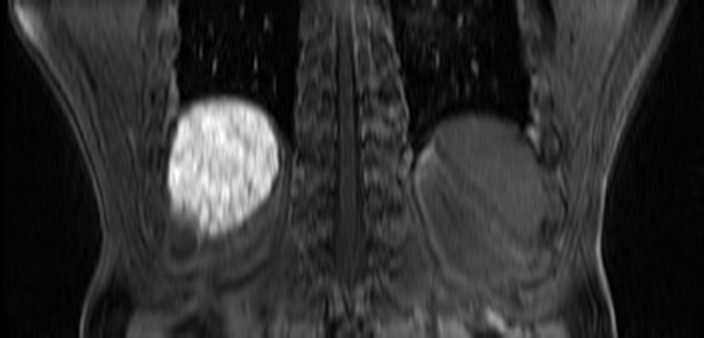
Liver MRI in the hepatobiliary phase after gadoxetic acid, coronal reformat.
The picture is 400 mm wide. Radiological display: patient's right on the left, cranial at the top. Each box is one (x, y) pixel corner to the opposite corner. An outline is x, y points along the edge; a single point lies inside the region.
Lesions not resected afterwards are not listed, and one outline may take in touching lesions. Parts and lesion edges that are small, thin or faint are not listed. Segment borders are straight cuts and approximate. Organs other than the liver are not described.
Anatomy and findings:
- Segment VI (right posterior section, inferior): (214, 188)
- Segment VII (right posterior section, superior): (214, 123)
- Focal liver lesion: (166, 222) to (199, 258); located in segment VI; longest diameter 27 mm here; darker than the surrounding parenchyma